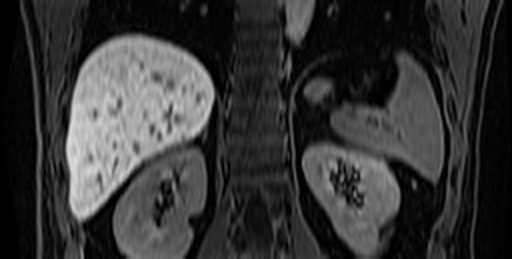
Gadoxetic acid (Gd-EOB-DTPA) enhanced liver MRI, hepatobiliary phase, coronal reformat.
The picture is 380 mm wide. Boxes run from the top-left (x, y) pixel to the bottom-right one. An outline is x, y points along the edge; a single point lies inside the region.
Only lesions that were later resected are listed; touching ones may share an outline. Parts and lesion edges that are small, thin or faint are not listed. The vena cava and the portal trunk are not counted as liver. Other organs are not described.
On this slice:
- Liver: outline 115,36 152,36 154,40 166,40 169,45 183,49 205,69 213,86 213,99 209,116 194,137 145,157 88,218 77,218 70,205 70,167 66,152 74,90 80,69 88,57
- Spleen: outline 402,53 421,65 433,86 431,95 445,150 441,172 434,181 393,149 347,141 332,124 334,114 342,113 356,121 372,121 385,130 400,128 388,110 398,91 398,57